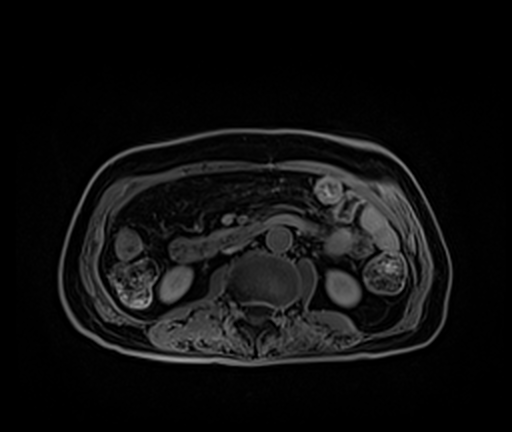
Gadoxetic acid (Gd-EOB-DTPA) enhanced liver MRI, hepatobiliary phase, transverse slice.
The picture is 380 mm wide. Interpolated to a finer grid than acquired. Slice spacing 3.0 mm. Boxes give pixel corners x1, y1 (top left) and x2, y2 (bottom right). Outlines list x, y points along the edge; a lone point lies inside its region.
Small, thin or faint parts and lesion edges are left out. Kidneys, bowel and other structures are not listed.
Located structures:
- Right back muscle group (paraspinal): outline 210,302 223,302 228,310 243,312 241,317 231,321 241,339 251,346 251,351 162,351 146,337 154,324 164,320 175,320 176,324 185,324 188,318
- Left back muscle group (paraspinal): outline 296,318 323,326 330,332 359,334 361,341 331,351 280,351 277,347 271,351 262,351 270,338 279,336 282,328 291,328